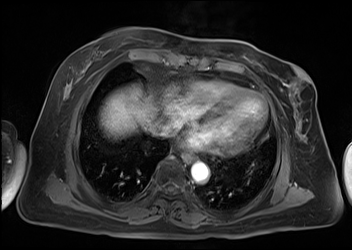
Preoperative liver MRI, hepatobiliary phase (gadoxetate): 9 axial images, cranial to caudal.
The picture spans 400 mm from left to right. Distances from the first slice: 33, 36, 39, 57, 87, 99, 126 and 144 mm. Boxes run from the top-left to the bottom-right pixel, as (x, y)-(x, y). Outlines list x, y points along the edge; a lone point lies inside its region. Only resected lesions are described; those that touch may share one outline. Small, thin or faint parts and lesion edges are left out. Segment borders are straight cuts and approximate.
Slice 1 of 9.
Seen here: S4 and S8.
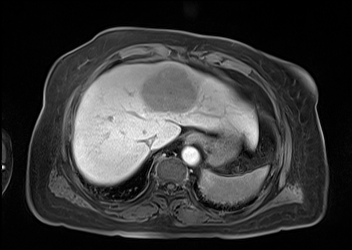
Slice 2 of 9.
Seen here: S1, S2, S4, S7 and S8. Lesion at (141, 63)-(196, 112), lying in S2 with extension into S4, 65 mm across on this slice, darker than the surrounding parenchyma.
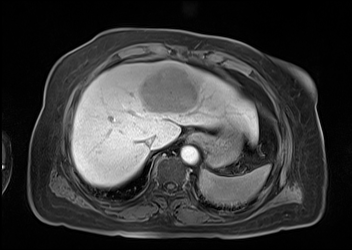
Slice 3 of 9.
Seen here: S1, S2, S4, S7 and S8. Lesion at (138, 63)-(196, 113), in S2 with extension into S4, longest diameter 68 mm here, darker than the surrounding parenchyma.
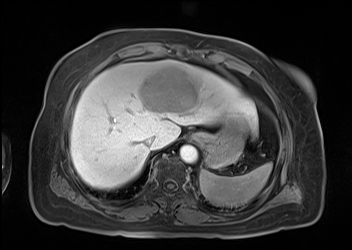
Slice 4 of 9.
Seen here: S1, S2, S4, S7 and S8. Lesion at (139, 63)-(197, 112), located in S2 with extension into S4, 68 mm across on this slice, hypointense to the surrounding liver.
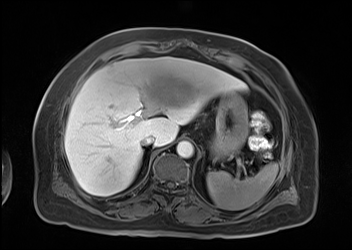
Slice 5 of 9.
Seen here: S1, S2, S4, S7 and S8. Lesion at (146, 74)-(194, 108), in S2, measuring 58 mm on this slice, darker than the surrounding parenchyma.
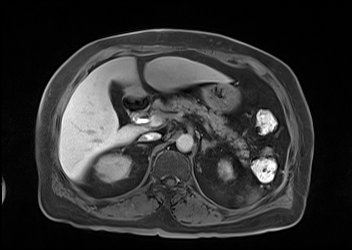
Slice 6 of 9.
Seen here: S3, S4, S5 and S6.
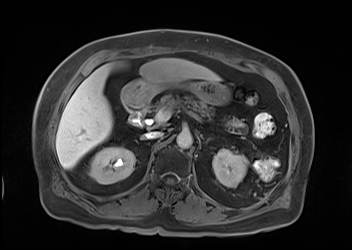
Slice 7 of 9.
Seen here: S3, S5 and S6.
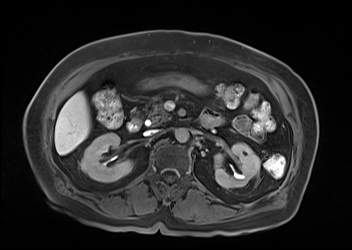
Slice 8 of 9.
Seen here: the liver.
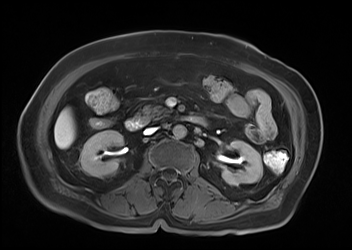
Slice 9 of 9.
Seen here: the liver.
Overall: lesion in S2, extending into S4, up to 69 mm across; later resected.